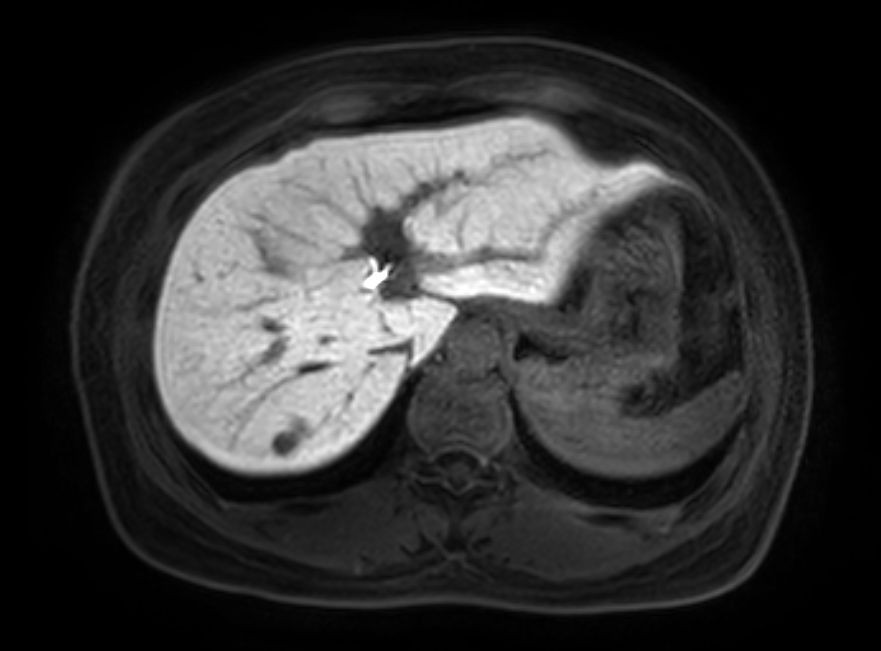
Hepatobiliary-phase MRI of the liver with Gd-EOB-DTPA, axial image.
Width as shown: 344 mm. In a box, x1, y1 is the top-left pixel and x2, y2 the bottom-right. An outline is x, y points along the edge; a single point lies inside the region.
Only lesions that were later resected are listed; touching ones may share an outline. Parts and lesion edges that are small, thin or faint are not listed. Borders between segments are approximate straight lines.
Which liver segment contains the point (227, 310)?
Segment VIII.
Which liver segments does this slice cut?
Segments I, III, IV, VII and VIII.
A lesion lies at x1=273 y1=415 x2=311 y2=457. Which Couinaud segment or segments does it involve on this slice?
Segment VII.
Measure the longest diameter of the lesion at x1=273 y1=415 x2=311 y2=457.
About 19 mm.
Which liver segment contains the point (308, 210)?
Segment IV.
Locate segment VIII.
Outline 196,212 381,318 395,342 384,350 161,392 154,365 156,315 171,257.